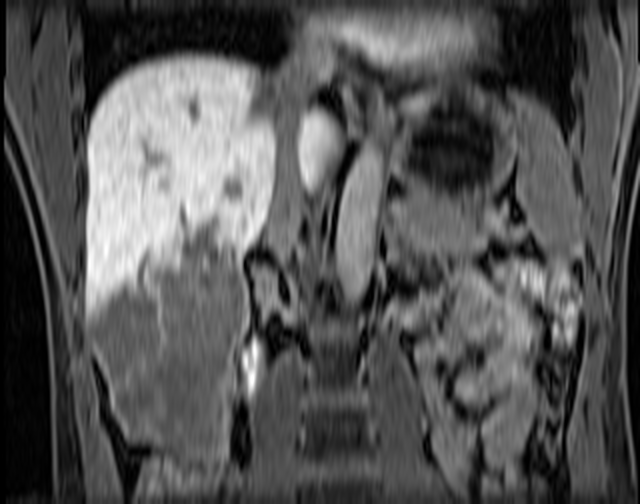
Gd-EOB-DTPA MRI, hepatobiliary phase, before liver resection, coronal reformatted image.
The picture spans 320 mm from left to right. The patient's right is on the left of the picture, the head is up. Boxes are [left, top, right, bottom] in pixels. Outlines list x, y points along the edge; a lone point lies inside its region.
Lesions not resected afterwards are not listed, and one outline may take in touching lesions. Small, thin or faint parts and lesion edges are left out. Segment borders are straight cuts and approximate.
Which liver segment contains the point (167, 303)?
Segment 5.
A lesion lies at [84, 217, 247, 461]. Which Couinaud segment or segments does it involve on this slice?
Segment 5.
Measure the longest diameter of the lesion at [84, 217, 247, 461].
About 124 mm.
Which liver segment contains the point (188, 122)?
Segment 8.
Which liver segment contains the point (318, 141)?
Segment 1.
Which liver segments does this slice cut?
Segments 1, 5 and 8.
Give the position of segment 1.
Outline 313,112 324,112 325,117 331,120 337,134 337,145 331,159 325,162 319,180 305,181 300,166 298,141 302,131 302,120 310,119.